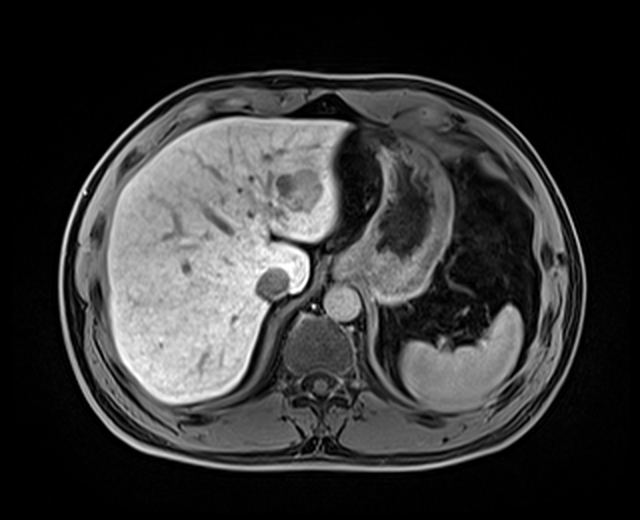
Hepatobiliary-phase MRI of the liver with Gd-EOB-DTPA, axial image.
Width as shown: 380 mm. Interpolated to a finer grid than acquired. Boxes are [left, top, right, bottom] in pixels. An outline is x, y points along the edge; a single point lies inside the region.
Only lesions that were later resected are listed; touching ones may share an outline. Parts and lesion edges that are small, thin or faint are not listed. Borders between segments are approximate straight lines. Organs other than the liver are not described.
Segment I occupies outline 270,240 287,240 307,254 309,275 303,289 292,293 288,276 281,269 266,269 262,265 260,252. Segment II occupies outline 254,118 339,120 347,124 331,154 331,175 337,190 337,217 335,225 319,239 288,241 274,233. Segment IV is seen at outline 236,116 255,120 273,224 271,239 259,253 142,169 182,134 202,124. Segment VII occupies outline 252,288 267,304 267,309 261,318 245,371 227,391 195,401 164,401 152,395 122,361 114,341 112,322. Segment VIII occupies outline 140,170 259,254 265,271 255,287 112,321 112,288 108,277 110,230 118,198. Lesion: outline 298,168 317,170 323,178 323,201 311,213 292,213 278,205 276,178 293,174, located in segment II, 31 mm across on this slice.